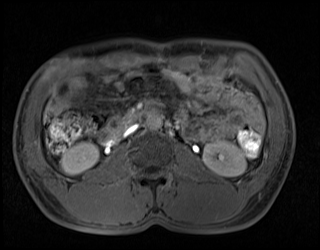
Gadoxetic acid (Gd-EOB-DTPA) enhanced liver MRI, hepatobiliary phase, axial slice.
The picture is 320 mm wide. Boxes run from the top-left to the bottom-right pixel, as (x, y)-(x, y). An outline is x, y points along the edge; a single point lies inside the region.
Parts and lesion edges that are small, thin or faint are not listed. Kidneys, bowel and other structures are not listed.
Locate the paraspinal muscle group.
Right paraspinal muscle group: (66, 184)-(149, 224). The left paraspinal muscle group lies at (157, 181)-(238, 221).